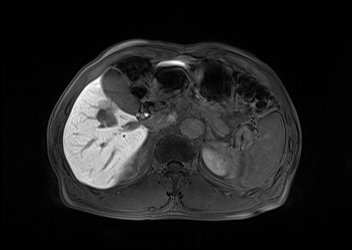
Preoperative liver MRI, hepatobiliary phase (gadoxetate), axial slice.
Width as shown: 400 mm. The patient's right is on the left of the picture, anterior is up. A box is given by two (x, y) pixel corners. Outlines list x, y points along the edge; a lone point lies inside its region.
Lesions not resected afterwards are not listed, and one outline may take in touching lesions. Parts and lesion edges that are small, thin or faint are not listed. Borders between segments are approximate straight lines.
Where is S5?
Outline (100, 76) (101, 77) (100, 86) (105, 95) (117, 104) (123, 111) (136, 117) (139, 124) (64, 135) (64, 129) (68, 117) (78, 96) (90, 82).
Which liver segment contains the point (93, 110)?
S5.
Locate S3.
Outline (165, 60) (178, 60) (181, 62) (183, 62) (184, 64) (187, 66) (186, 67) (184, 67) (181, 65) (161, 65) (160, 66) (157, 66) (157, 64) (159, 62).
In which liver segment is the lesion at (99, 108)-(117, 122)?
S5.
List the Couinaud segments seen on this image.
S3, S5 and S6.